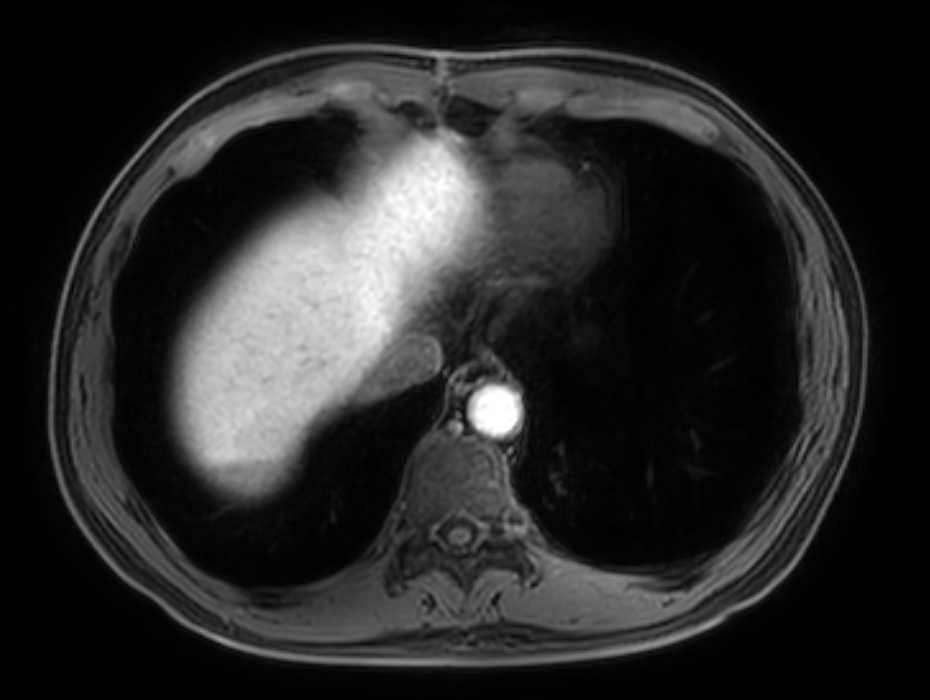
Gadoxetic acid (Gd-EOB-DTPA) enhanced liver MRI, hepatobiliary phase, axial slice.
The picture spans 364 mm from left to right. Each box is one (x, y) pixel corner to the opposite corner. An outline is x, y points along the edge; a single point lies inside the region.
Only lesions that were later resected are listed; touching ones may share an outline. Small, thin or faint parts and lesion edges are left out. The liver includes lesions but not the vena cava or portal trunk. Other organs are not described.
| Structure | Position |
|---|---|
| liver | outline 413,134 441,134 468,163 473,230 463,255 431,305 389,337 341,404 309,437 284,485 261,493 219,487 195,463 182,427 178,341 187,320 203,305 217,279 251,250 263,232 302,207 355,204 386,146 |
No lesion that was later resected is cut by this slice.